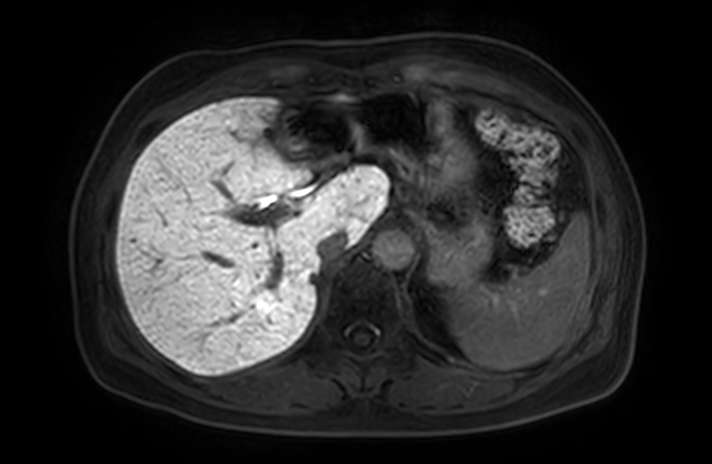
Gd-EOB-DTPA MRI, hepatobiliary phase, before liver resection, transverse slice.
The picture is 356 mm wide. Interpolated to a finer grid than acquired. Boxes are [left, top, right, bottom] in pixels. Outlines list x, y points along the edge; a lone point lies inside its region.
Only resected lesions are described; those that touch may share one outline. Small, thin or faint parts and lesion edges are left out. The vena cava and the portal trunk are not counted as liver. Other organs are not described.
Findings:
- Liver: outline 234,98 273,102 261,143 307,174 291,189 256,195 237,214 242,224 279,228 299,216 324,184 356,166 379,168 387,197 355,243 336,231 315,246 319,263 309,276 315,305 297,339 249,365 198,373 162,353 134,321 118,273 118,222 144,150 178,120
- Spleen: outline 574,218 585,218 589,224 589,291 577,329 547,355 517,367 492,367 470,357 460,345 460,338 454,335 448,296 464,288 499,290 529,276 554,257 562,234